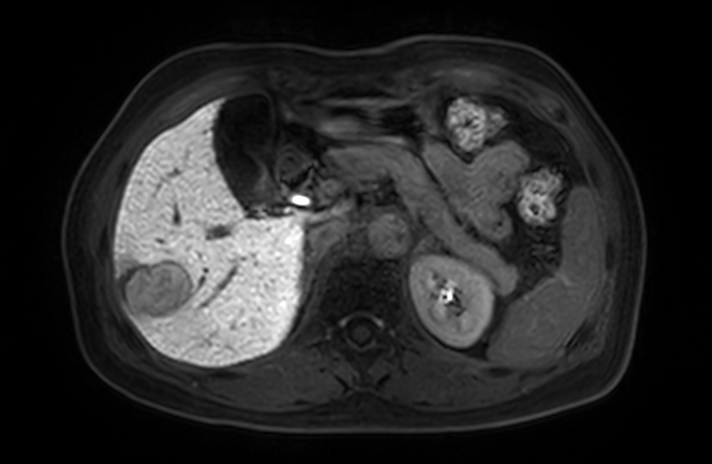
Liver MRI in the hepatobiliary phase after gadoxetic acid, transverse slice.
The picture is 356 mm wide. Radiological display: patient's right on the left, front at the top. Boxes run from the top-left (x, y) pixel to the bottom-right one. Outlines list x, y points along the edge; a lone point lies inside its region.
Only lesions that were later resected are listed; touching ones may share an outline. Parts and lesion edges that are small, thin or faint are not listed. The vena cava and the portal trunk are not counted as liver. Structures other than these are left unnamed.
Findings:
- Liver: outline 208,104 215,106 211,120 215,163 243,213 254,220 295,218 301,228 297,303 285,335 265,353 225,365 192,363 154,347 128,319 116,283 116,222 128,180 140,156 152,140
- Spleen: outline 574,190 589,190 601,230 601,257 589,307 553,351 531,363 500,363 490,346 508,308 535,294 560,269 562,228
- Right paraspinal musculature: outline 304,352 336,366 347,362 357,377 350,383 343,375 334,375 341,393 329,401 291,405 238,403 214,389 214,380 239,384 248,376 297,360
- Left paraspinal musculature: outline 408,352 471,370 478,376 515,376 521,372 523,377 511,389 475,403 430,405 425,399 386,399 382,390 390,376 384,373 376,383 372,366 385,356 398,372 407,372
- Lesion: outline 164,260 175,260 189,274 191,295 169,317 138,317 122,301 118,280 138,264; longest diameter 38 mm here; hypointense relative to the liver